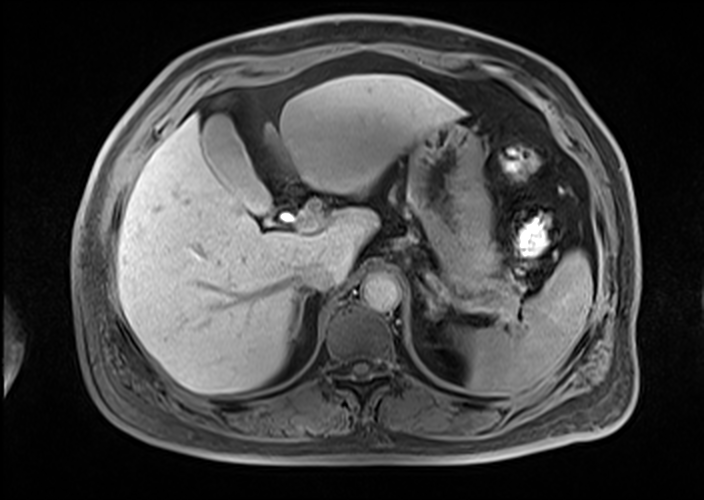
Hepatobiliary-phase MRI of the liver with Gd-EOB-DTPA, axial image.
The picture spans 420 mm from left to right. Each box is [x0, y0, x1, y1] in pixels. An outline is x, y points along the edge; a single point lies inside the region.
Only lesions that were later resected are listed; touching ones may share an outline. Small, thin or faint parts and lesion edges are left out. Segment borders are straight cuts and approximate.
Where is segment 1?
Outline 346,208 371,210 379,218 379,227 357,248 357,255 345,277 334,281 323,265 300,257 300,238 319,236.
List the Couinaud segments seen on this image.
Segments 1, 3, 5 and 6.
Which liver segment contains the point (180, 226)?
Segment 5.
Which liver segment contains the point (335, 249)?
Segment 1.
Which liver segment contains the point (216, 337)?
Segment 6.